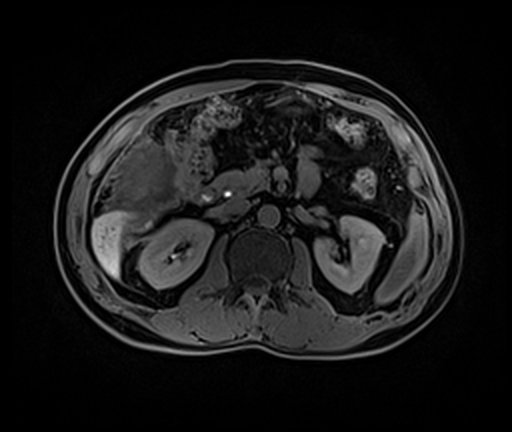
Preoperative liver MRI, hepatobiliary phase (gadoxetate), transverse slice.
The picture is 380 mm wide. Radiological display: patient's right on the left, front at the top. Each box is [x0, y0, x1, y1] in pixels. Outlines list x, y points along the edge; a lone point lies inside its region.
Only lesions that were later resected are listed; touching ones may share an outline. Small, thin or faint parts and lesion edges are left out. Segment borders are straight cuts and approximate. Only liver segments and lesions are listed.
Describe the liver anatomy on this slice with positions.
Segment V is seen at outline 146,140 155,140 169,150 179,172 177,201 169,207 154,211 149,223 139,229 130,229 122,225 119,228 121,233 92,233 94,216 108,211 106,198 114,189 118,164. Segment VI lies at outline 92,234 121,234 117,244 121,275 108,275 100,265 92,249. The hepatic lesion occupies outline 148,142 155,142 171,154 171,163 179,172 177,201 161,209 108,207 106,198 114,189 114,178 124,158 134,148, lying in segment V, measuring 62 mm on this slice, darker than the surrounding parenchyma.